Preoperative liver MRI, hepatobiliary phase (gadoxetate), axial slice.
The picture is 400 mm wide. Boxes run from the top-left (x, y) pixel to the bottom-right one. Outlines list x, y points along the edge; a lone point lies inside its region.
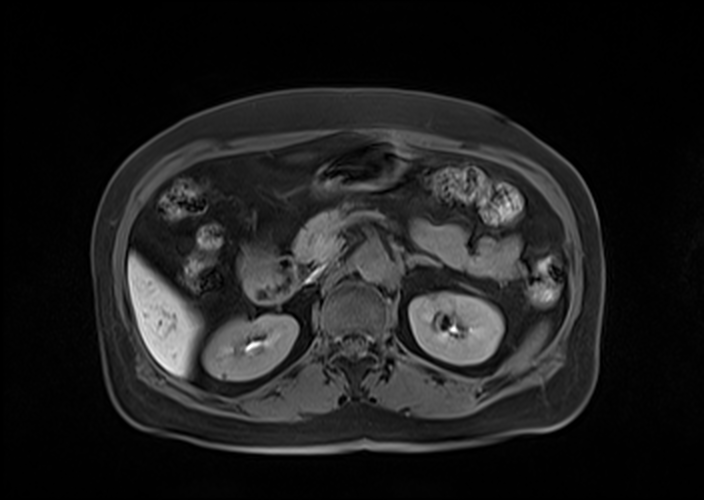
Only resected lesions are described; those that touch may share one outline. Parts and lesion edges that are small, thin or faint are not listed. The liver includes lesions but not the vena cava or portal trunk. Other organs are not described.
The liver lies at outline 132,256 181,302 197,324 187,369 181,375 168,371 152,355 140,333 128,285 128,262. The spleen is seen at outline 540,322 545,322 547,329 539,347 513,371 502,373 500,368 528,343 528,338. The right paraspinal muscle group occupies (242, 366) to (347, 419). Left paraspinal muscle group: (364, 364) to (475, 417).
This slice passes through no resected lesion.